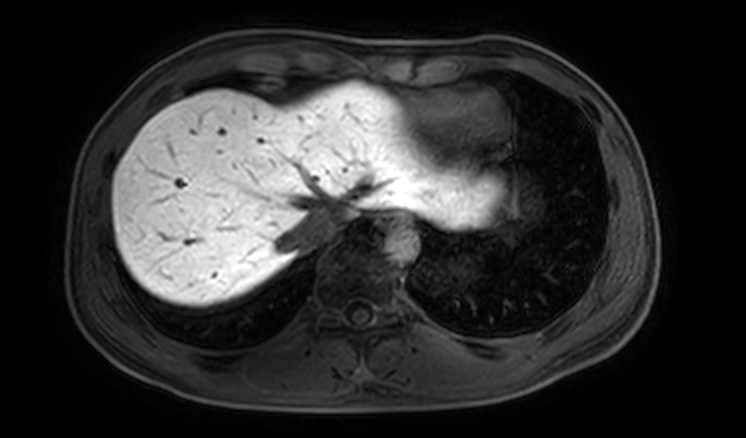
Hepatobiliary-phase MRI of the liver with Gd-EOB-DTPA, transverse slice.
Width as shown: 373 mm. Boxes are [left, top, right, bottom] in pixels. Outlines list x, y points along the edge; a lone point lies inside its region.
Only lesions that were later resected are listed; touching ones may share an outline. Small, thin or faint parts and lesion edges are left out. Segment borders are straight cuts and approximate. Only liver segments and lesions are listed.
Segment II is seen at [302, 82, 507, 229]. Segment IV occupies outline 220,86 243,90 272,108 295,108 301,102 313,194 305,202 307,205 156,115 176,100. Segment VII: outline 280,246 282,250 297,252 289,269 217,305 162,299 134,279. Segment VIII is seen at outline 152,114 303,202 309,210 307,215 281,238 279,247 130,277 120,255 114,184 122,158.
No resected lesion lies on this slice.